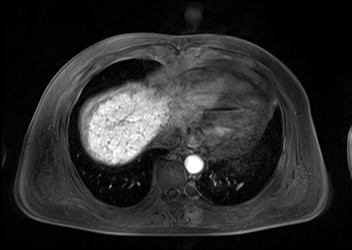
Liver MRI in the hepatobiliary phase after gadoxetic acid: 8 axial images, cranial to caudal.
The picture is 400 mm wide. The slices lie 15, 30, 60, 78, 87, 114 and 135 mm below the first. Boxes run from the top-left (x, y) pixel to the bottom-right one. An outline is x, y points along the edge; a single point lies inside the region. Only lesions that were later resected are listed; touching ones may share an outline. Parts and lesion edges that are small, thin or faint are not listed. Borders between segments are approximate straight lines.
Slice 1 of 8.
Seen here: segments II, IV, VII and VIII.
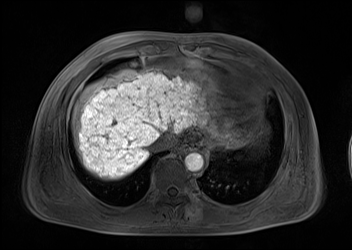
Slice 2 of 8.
Seen here: segments II, IV, VII and VIII.
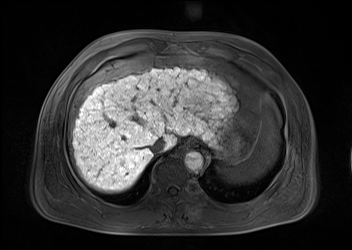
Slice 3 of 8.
Seen here: segments I, II, IV, VII and VIII.
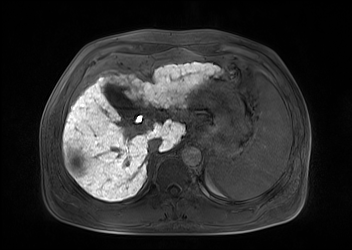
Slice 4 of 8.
Seen here: segments I, III, IV, V and VI. Lesion at (65, 147) to (86, 177), lying in segment VI, longest diameter 37 mm here, darker than the surrounding parenchyma.
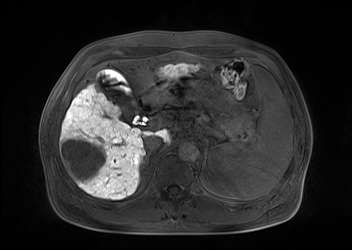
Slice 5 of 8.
Seen here: segments I, III, V and VI. Lesion at (61, 138) to (105, 181), in segment VI with extension into segment V, 56 mm across on this slice, hypointense relative to the liver.
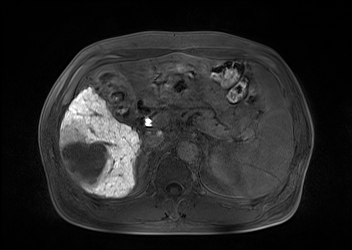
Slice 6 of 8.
Seen here: segments V and VI. Lesion at (62, 142) to (107, 185), located in segment VI, longest diameter 56 mm here, hypointense to the surrounding liver.
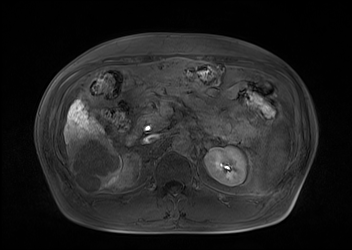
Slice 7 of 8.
Seen here: segments V and VI. Lesion at (69, 137) to (120, 192), located in segment VI, 64 mm across on this slice, hypointense relative to the liver.
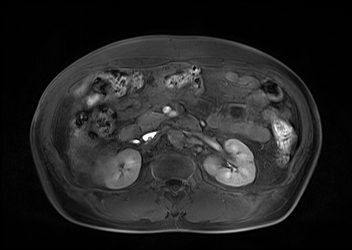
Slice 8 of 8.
Seen here: segment VI. Lesion at (70, 132) to (98, 171), located in segment VI, longest diameter 46 mm here.
Impression: lesion in segment VI, up to 64 mm across; later resected. Histology of the resected specimen: hepatocellular carcinoma. Pathology of the surrounding liver: fibrosis or cirrhosis.